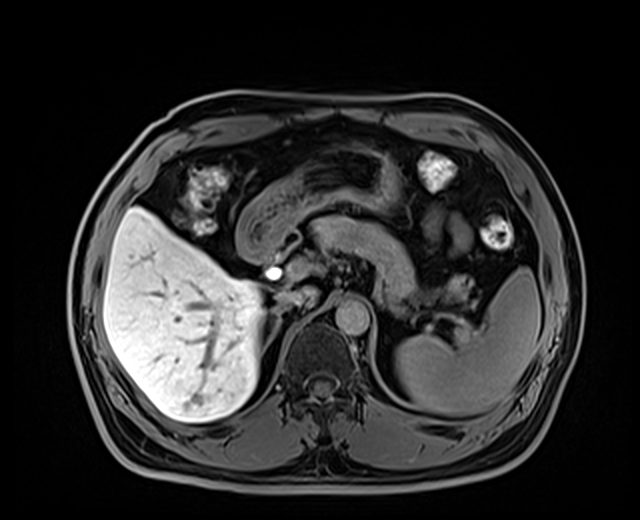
Liver MRI in the hepatobiliary phase after gadoxetic acid, axial slice.
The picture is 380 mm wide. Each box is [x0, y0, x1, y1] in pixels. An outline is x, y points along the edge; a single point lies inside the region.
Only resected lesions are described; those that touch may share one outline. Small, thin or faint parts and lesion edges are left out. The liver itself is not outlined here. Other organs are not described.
{"spleen": "outline 522,270 529,272 537,290 537,333 513,383 493,401 469,411 432,409 422,405 400,379 400,346 414,338 433,338 456,354 469,352 486,337 498,292", "liver lesion": "outline 194,392 197,392 198,394 200,392 202,394 215,394 217,399 215,401 208,401 201,407 194,407 189,413 184,413 182,402 189,400 194,395; 22 mm across on this slice"}